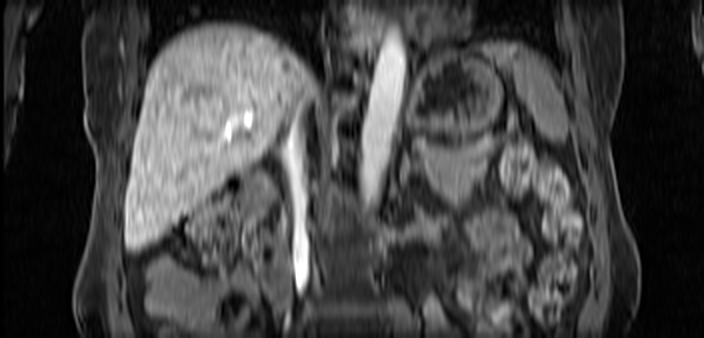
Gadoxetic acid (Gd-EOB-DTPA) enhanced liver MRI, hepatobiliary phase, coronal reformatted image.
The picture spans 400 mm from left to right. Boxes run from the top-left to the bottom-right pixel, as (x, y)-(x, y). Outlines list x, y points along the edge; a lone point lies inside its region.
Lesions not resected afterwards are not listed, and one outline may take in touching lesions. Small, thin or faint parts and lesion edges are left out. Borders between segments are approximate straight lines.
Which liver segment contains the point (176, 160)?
Couinaud segment V.
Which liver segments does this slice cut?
Couinaud segments V, VII and VIII.